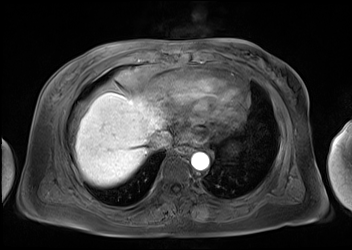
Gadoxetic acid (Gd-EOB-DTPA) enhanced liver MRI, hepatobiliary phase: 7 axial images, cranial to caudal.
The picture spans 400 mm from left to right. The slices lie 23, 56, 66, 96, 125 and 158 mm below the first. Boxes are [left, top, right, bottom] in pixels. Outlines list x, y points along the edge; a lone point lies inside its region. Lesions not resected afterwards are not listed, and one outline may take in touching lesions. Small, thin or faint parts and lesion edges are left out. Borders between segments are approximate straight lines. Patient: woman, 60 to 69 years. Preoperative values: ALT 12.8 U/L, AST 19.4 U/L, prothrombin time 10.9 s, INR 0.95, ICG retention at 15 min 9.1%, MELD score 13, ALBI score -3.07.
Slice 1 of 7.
Shows segments II, IV, VII and VIII.
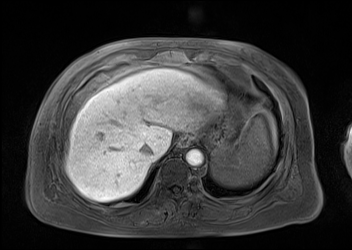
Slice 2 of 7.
Shows segments I, II, IV, VII and VIII.
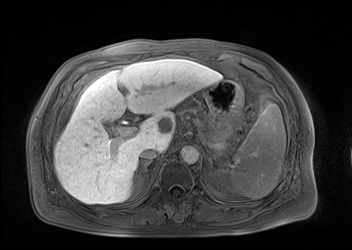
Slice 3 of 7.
Shows segments I, III, IV, V and VI. Hepatic lesion at [157, 116, 173, 134], located in segment I, 22 mm across on this slice, hypointense to the surrounding liver.
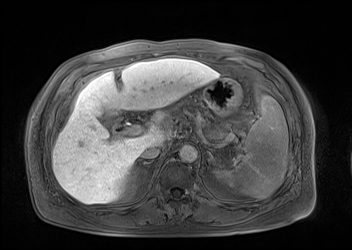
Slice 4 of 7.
Shows segments I, III, IV, V and VI. Hepatic lesion at [156, 116, 169, 131], in segment I, 21 mm across on this slice, hypointense to the surrounding liver.
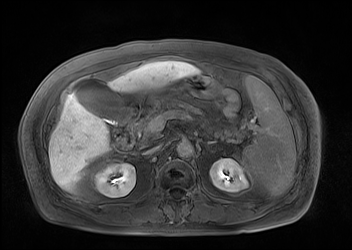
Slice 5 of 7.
Shows segments III, V and VI.
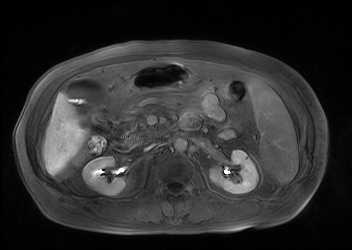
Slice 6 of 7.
Shows segments V and VI.
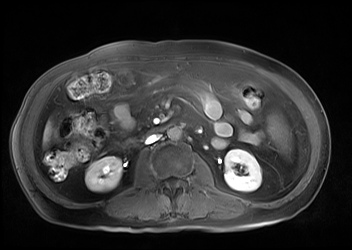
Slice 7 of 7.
Shows the liver.
Impression: hepatic lesion in segment I, up to 22 mm across; later resected. Pathology after resection: hepatocellular carcinoma. Non-tumoral liver on pathology: fibrosis or cirrhosis.
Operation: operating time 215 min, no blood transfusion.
Outcome: no grade B/C post-hepatectomy liver failure.